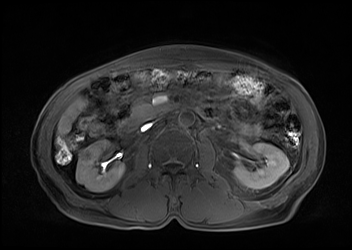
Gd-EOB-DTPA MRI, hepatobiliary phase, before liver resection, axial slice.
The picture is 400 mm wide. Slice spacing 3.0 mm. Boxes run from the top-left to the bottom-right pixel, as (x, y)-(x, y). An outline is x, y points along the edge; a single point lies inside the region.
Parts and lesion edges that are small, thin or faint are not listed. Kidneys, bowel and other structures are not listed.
Anatomy and findings:
- Right paraspinal muscle group: (109, 181)-(169, 221)
- Left paraspinal muscle group: (178, 180)-(242, 223)